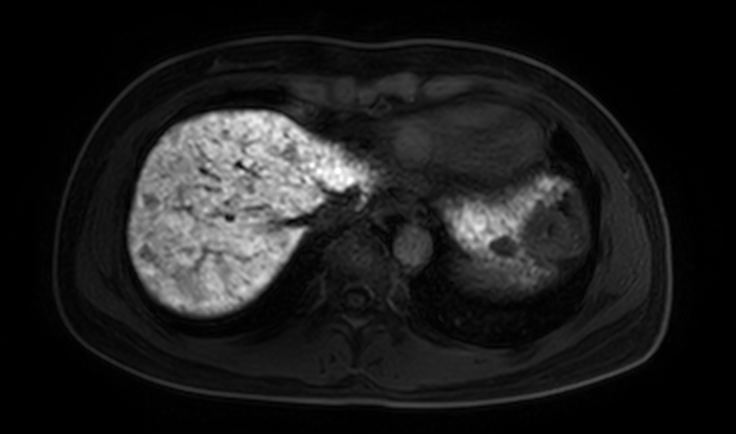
Gadoxetic acid (Gd-EOB-DTPA) enhanced liver MRI, hepatobiliary phase, transverse slice.
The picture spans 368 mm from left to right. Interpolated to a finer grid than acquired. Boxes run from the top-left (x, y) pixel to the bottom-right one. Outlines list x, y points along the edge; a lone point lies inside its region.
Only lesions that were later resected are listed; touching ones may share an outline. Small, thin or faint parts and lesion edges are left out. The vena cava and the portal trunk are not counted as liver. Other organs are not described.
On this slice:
- Liver: (128, 110) to (361, 313) and (448, 176) to (589, 281)
- Focal liver lesion: (490, 236) to (517, 257) and (526, 192) to (589, 263); 37 mm across on this slice (largest piece); hypointense to the surrounding liver